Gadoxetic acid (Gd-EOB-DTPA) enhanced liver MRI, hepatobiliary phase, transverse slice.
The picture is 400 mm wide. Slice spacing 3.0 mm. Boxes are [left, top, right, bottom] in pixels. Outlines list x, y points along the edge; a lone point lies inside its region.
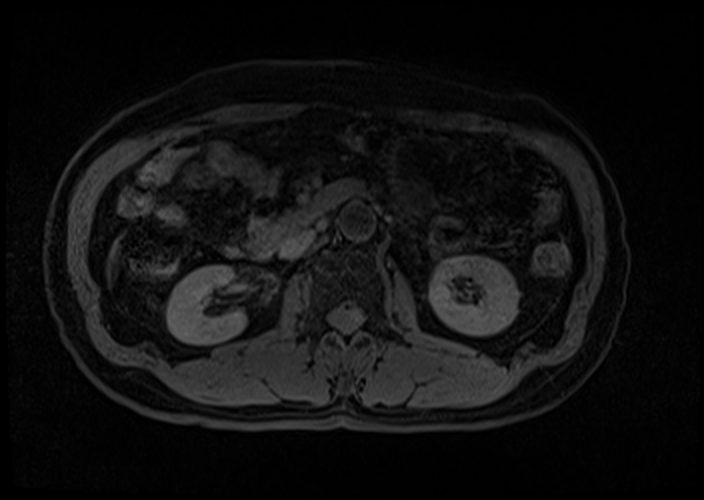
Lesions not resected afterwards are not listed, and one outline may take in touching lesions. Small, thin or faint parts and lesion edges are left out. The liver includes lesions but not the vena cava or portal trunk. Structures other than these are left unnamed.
{"right paraspinal musculature": "[178, 344, 339, 403]", "left paraspinal musculature": "[354, 344, 509, 405]"}
No lesion that was later resected is cut by this slice.